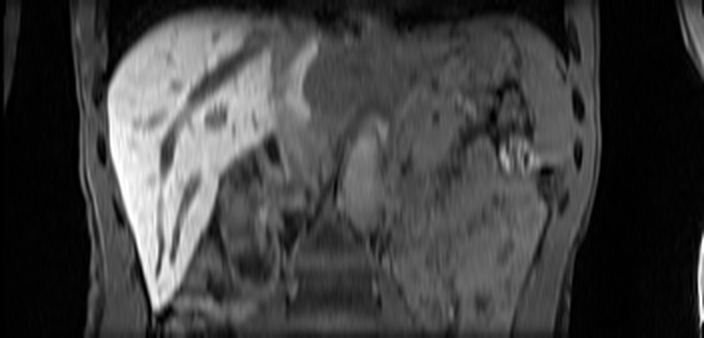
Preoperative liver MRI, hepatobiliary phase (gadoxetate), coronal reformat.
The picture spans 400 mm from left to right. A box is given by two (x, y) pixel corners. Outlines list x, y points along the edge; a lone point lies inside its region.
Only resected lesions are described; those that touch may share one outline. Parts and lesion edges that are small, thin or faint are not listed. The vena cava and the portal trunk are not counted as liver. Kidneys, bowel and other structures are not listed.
The liver lies at outline (182, 11) (235, 11) (270, 26) (277, 100) (307, 37) (356, 42) (377, 69) (410, 63) (411, 83) (352, 115) (288, 120) (294, 112) (279, 105) (269, 135) (227, 165) (179, 289) (153, 311) (106, 107) (130, 48). Spleen: outline (529, 42) (545, 43) (553, 54) (553, 67) (561, 80) (565, 101) (563, 141) (567, 157) (554, 168) (552, 159) (546, 157) (534, 141) (538, 117) (528, 93) (530, 64) (524, 56). Lesion: outline (327, 37) (342, 42) (349, 53) (352, 48) (372, 53) (375, 72) (397, 80) (375, 85) (385, 91) (381, 96) (384, 105) (357, 105) (352, 115) (310, 114) (300, 85) (304, 70) (318, 48) (326, 46), 56 mm across on this slice, hypointense relative to the liver.